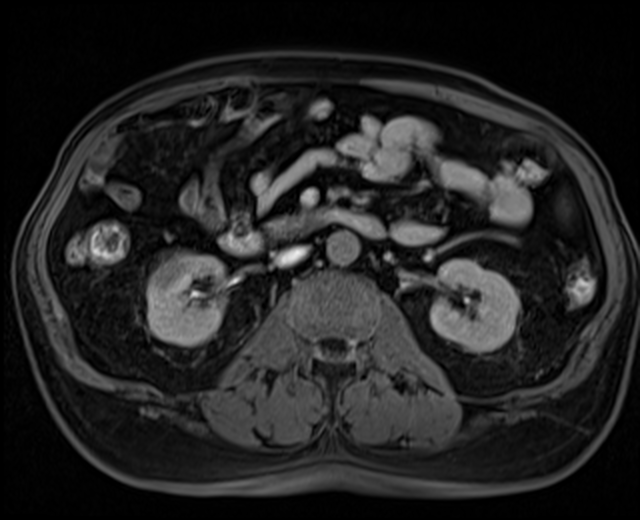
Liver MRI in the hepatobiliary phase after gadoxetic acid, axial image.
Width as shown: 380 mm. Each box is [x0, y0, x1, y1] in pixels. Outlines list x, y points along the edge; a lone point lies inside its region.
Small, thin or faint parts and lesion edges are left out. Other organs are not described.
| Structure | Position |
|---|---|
| right back muscle group (paraspinal) | outline 284,376 289,376 292,384 298,376 305,376 321,394 325,409 311,424 307,441 282,443 275,435 256,429 259,445 250,447 218,433 202,413 206,398 256,380 269,386 |
| left back muscle group (paraspinal) | outline 372,372 389,376 404,398 433,394 453,402 459,410 453,435 443,445 430,445 427,449 410,447 407,437 395,435 377,445 362,443 344,415 344,406 348,388 360,378 365,380 |